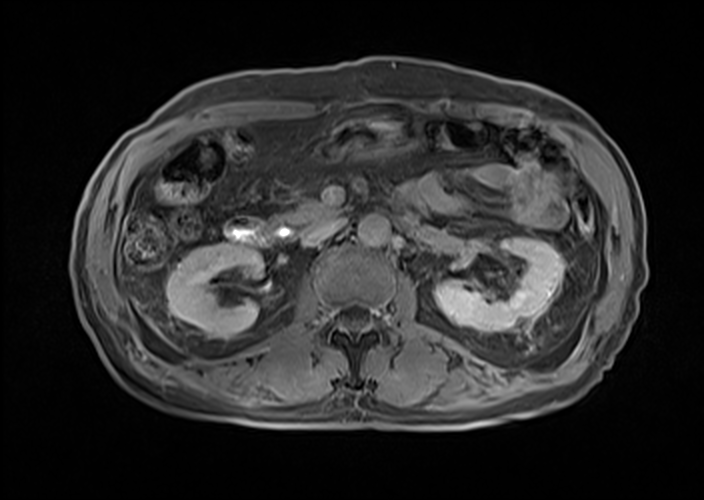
Hepatobiliary-phase MRI of the liver with Gd-EOB-DTPA, axial image.
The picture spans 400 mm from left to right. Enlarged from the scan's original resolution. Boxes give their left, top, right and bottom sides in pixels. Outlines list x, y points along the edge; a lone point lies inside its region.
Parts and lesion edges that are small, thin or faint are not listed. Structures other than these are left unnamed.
The right back muscle group (paraspinal) is seen at left=208, top=342, right=349, bottom=405. The left back muscle group (paraspinal) occupies left=366, top=348, right=505, bottom=409.